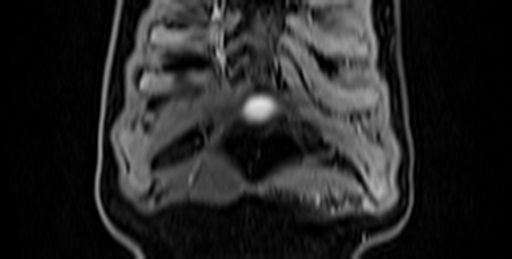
Gd-EOB-DTPA MRI, hepatobiliary phase, before liver resection, coronal reconstruction from the axial series.
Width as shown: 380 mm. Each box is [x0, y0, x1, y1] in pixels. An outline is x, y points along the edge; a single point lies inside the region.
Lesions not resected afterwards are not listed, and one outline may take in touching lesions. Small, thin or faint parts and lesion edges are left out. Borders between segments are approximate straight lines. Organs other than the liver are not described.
{"segment III (left lateral section, inferior)": "(256, 108)"}
This slice passes through no resected lesion.